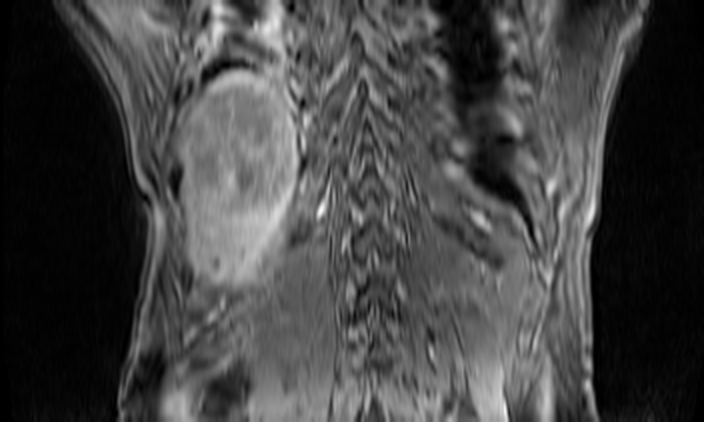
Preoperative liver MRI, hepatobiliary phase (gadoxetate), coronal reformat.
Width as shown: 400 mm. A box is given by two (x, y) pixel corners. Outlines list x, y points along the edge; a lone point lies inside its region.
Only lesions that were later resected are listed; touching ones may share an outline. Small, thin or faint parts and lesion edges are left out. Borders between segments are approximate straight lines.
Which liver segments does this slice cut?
Segment 7.
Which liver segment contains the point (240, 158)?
Segment 7.
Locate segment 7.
Outline (217, 74) (264, 74) (265, 83) (285, 96) (281, 119) (293, 138) (295, 172) (285, 186) (291, 193) (273, 246) (247, 265) (254, 274) (209, 273) (186, 241) (192, 233) (180, 188) (186, 177) (184, 138) (194, 130) (192, 106).